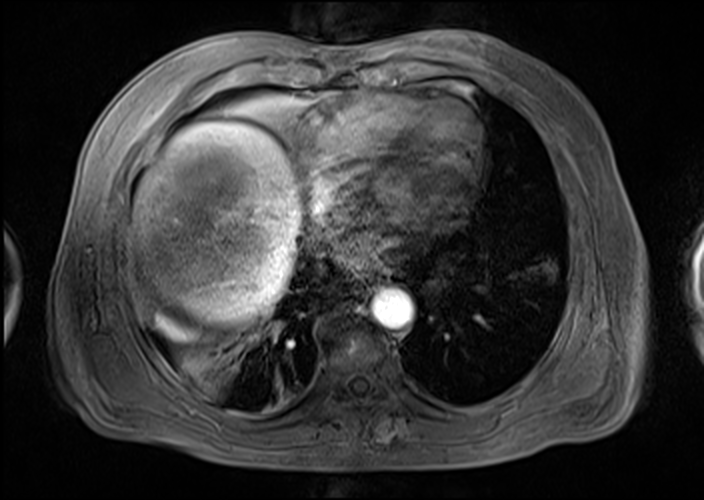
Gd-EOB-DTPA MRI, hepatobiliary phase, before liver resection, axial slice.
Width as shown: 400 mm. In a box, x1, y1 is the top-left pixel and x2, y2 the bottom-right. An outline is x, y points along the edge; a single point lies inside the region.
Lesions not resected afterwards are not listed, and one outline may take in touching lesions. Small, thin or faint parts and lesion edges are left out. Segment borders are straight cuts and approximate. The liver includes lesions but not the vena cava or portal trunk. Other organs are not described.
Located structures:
- Liver: x1=132 y1=120 x2=299 y2=321
- Lesion: x1=140 y1=140 x2=271 y2=303; lying in segment VIII; 97 mm across on this slice; hypointense to the surrounding liver